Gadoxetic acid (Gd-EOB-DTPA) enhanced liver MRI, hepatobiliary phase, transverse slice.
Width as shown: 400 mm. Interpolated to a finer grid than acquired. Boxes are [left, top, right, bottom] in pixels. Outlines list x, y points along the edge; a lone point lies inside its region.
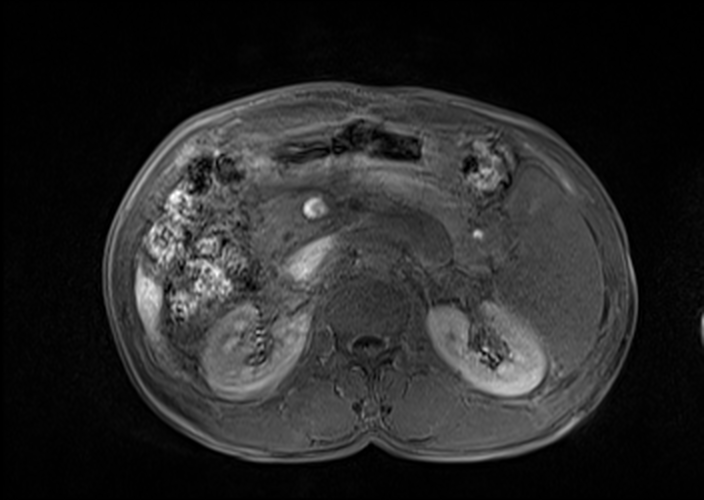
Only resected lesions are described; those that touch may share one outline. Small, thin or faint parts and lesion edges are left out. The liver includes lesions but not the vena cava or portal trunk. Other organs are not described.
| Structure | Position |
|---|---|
| liver | box [136, 274, 163, 339] and point (305, 129) |
| spleen | [500, 170, 601, 369] |
| right paraspinal muscle group (erector spinae) | [218, 372, 361, 449] |
| left paraspinal muscle group (erector spinae) | (427, 409) |
No resected lesion lies on this slice.